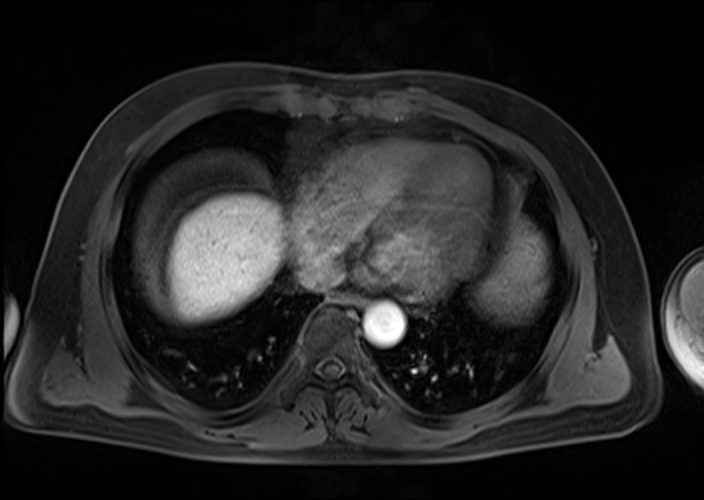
Hepatobiliary-phase MRI of the liver with Gd-EOB-DTPA, axial slice.
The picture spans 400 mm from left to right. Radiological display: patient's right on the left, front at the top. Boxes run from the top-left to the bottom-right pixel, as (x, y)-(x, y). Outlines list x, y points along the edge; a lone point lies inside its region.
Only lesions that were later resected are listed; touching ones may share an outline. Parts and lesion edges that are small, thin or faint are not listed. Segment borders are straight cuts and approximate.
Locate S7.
Outline (172, 296) (251, 297) (248, 297) (245, 301) (242, 301) (239, 305) (236, 305) (233, 309) (230, 309) (221, 315) (208, 317) (207, 319) (188, 319) (178, 311) (178, 306) (176, 305) (176, 302).
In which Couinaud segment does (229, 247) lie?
S8.
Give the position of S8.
Outline (228, 196) (251, 196) (257, 200) (281, 238) (279, 263) (253, 295) (172, 295) (170, 246) (180, 224) (204, 204).
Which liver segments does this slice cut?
S7 and S8.